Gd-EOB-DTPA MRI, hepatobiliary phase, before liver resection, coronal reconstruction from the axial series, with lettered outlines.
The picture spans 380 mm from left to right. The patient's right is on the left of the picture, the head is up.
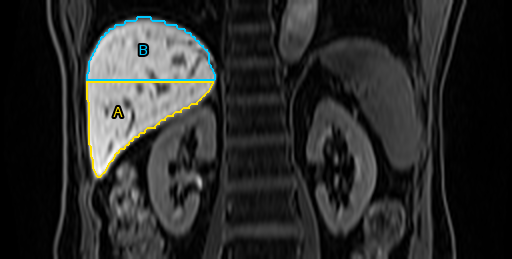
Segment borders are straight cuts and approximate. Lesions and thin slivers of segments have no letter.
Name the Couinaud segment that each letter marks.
A: segment 6
B: segment 7